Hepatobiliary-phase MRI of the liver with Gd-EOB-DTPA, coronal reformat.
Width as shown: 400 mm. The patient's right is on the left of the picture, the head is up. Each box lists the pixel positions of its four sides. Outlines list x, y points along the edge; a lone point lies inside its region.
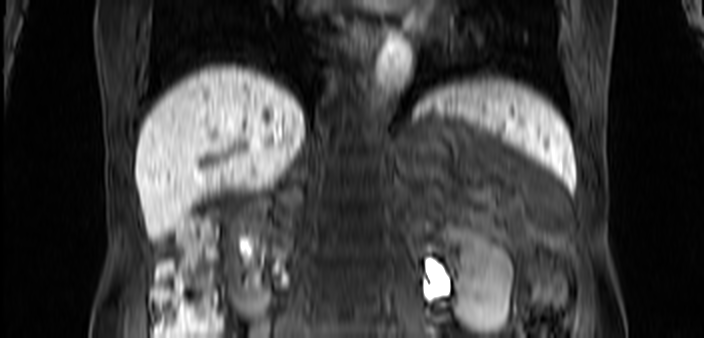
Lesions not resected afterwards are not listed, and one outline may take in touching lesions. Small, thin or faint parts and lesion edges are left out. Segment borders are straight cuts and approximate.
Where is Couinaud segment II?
Outline (471, 74) (504, 74) (507, 79) (516, 79) (519, 85) (527, 85) (529, 90) (544, 95) (561, 120) (412, 120) (412, 112) (436, 85) (454, 85) (457, 79) (468, 79).
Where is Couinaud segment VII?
Outline (211, 63) (238, 63) (241, 69) (250, 69) (253, 74) (272, 79) (297, 101) (303, 120) (148, 120) (150, 112) (172, 85) (178, 85) (189, 74) (208, 69).
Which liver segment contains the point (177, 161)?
Couinaud segment VI.
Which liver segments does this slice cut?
Couinaud segments II, III, VI and VII.
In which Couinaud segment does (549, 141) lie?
Couinaud segment III.
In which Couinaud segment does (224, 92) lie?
Couinaud segment VII.